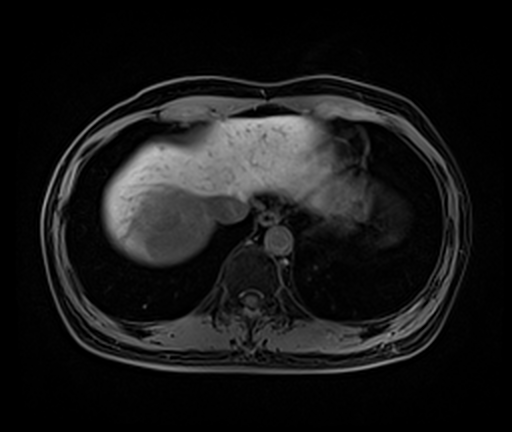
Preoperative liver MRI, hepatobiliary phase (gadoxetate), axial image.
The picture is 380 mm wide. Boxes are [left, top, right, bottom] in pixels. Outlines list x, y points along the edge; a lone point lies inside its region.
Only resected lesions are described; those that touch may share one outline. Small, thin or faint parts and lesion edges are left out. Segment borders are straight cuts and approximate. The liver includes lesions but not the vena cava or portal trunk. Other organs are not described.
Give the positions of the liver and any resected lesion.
The liver occupies outline 270,116 299,116 317,128 315,151 337,190 337,201 329,211 273,189 252,191 247,197 216,193 203,200 211,212 213,233 197,253 160,263 132,255 114,239 106,221 106,196 112,182 140,150 152,144 197,146 218,122. The lesion is seen at outline 152,190 173,190 187,194 209,208 213,233 209,243 201,251 173,263 160,263 142,259 124,249 130,210 140,198, lying in S7, partly also S8, 70 mm across on this slice, darker than the surrounding parenchyma.